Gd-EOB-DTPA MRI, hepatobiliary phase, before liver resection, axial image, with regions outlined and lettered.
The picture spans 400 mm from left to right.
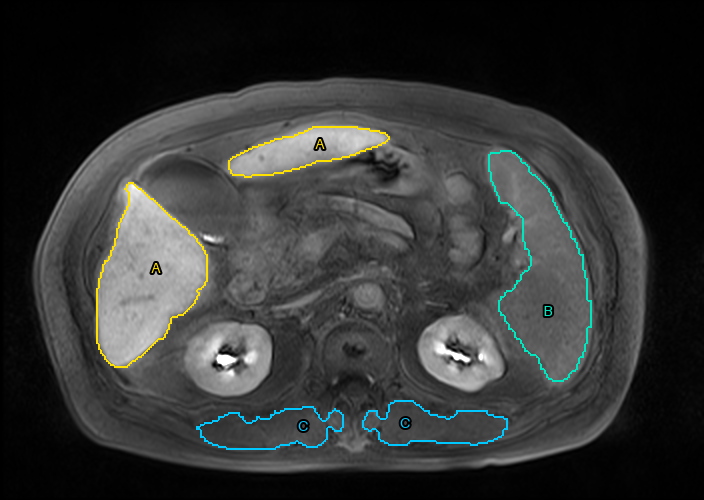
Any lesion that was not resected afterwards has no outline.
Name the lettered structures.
A: liver
B: spleen
C: back muscle group (paraspinal)